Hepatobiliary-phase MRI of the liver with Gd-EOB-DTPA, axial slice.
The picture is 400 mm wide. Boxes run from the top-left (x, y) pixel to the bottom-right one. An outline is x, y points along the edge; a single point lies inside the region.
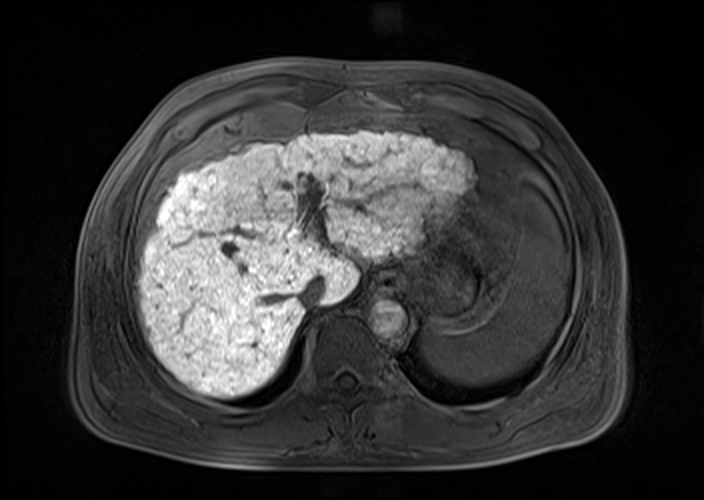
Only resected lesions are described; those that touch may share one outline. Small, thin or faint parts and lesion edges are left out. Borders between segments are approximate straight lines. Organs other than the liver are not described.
Segment I (caudate lobe) is seen at (314, 252) to (359, 305). Segment II (left lateral section, superior) is seen at (302, 130) to (477, 265). Segment IV (left medial section): outline 298,136 303,142 317,249 321,252 315,263 176,185 182,176 243,154 254,144 285,144. Segment VII (right posterior section, superior): (142, 298) to (303, 397). Segment VIII (right anterior section, superior) occupies outline 170,186 187,190 309,260 315,266 315,277 297,297 142,309 140,272 144,246 156,231 156,212.
This slice passes through no resected lesion.